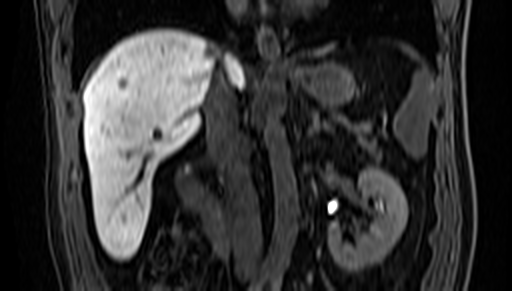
Gd-EOB-DTPA MRI, hepatobiliary phase, before liver resection, coronal reformatted image.
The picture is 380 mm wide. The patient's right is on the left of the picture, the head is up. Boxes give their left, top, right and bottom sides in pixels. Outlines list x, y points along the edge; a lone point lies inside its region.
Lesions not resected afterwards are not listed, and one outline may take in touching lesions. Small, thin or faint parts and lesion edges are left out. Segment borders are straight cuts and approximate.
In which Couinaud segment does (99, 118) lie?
Segment 5.
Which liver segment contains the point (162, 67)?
Segment 8.
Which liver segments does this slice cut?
Segments 1, 5, 6 and 8.
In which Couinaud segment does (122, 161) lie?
Segment 6.